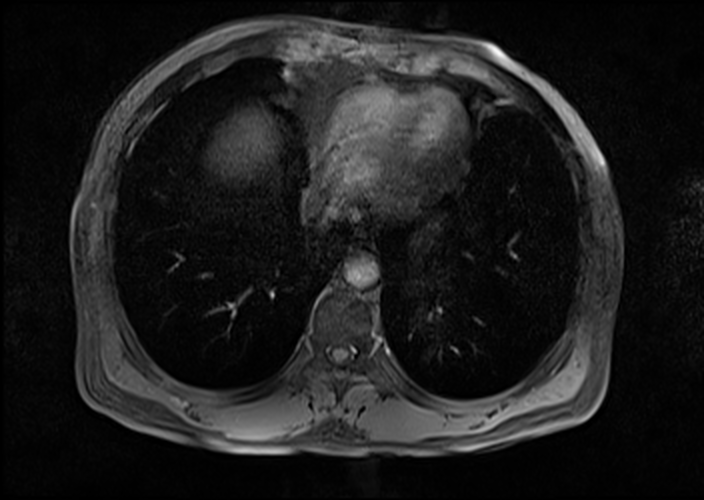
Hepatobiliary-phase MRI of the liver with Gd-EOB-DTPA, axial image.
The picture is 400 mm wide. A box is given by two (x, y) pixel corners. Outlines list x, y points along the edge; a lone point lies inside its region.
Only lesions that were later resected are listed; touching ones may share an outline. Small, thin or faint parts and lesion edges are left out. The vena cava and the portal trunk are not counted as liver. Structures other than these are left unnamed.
Liver: outline (244, 110) (257, 110) (273, 124) (279, 134) (279, 147) (273, 159) (253, 175) (222, 177) (208, 165) (208, 144) (224, 120).
No resected lesion lies on this slice.